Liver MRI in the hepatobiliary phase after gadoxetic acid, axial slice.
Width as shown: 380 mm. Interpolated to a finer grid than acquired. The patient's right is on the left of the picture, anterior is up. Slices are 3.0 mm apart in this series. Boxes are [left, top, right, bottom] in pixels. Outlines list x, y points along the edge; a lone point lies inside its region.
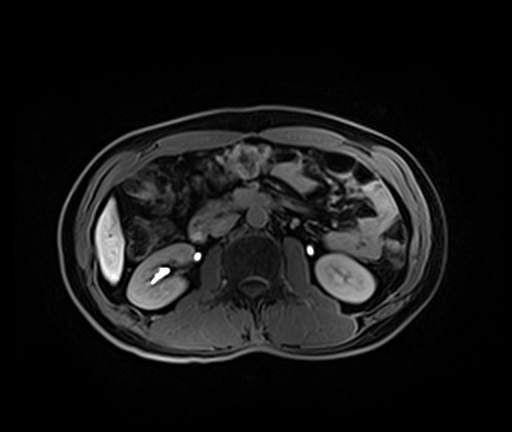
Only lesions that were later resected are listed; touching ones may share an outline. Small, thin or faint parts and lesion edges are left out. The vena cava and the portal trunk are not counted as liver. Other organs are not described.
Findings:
- Liver: [96, 200, 123, 281]
- Right back muscle group (paraspinal): [150, 306, 251, 347]
- Left back muscle group (paraspinal): [260, 302, 355, 347]